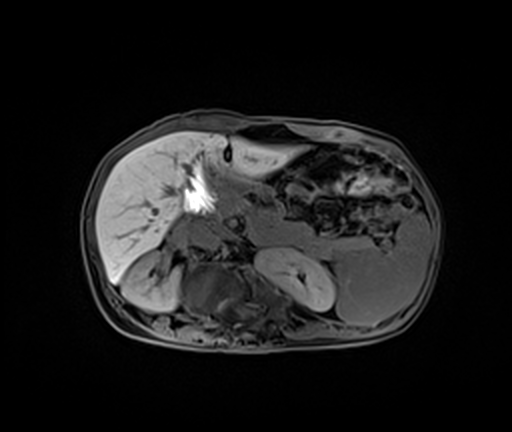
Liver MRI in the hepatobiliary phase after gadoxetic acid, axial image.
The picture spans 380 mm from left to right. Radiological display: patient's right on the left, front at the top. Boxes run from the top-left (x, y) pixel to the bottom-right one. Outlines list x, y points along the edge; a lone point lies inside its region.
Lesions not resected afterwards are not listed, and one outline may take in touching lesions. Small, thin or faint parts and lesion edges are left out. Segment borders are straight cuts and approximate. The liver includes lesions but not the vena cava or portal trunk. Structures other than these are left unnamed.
The liver is seen at outline 178,132 205,132 223,136 227,140 221,152 223,163 212,163 203,153 198,153 183,164 185,179 177,188 177,215 169,222 161,241 138,255 114,283 106,273 96,235 96,212 106,180 114,166 126,154 148,142 and box (230, 138) to (301, 177). The spleen is seen at (332, 216) to (429, 323).
This slice passes through no resected lesion.